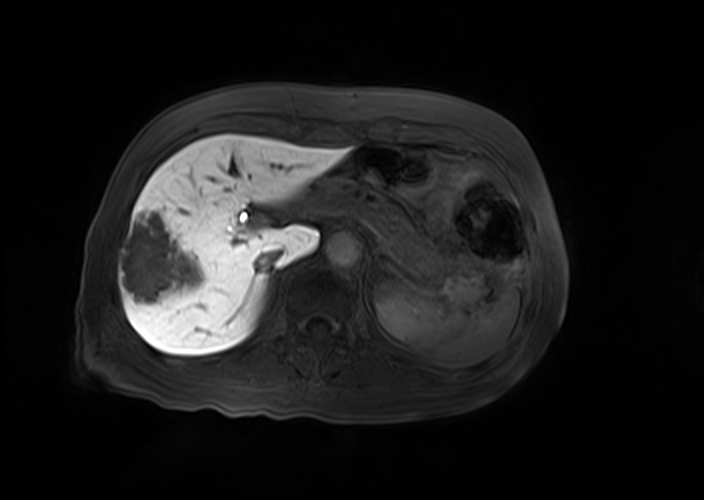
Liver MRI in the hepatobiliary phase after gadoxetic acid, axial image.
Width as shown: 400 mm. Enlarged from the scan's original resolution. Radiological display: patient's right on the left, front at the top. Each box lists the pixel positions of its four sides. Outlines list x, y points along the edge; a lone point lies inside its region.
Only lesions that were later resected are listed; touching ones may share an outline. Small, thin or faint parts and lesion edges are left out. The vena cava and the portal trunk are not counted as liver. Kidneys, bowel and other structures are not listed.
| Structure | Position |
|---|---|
| liver | outline (224, 134) (351, 149) (297, 193) (277, 201) (250, 199) (251, 205) (239, 212) (235, 225) (258, 238) (260, 228) (292, 224) (319, 232) (317, 247) (285, 267) (274, 265) (283, 249) (257, 254) (253, 273) (265, 276) (265, 291) (249, 335) (221, 351) (172, 355) (148, 343) (124, 313) (118, 289) (122, 236) (138, 196) (158, 168) (192, 142) |
| spleen | outline (512, 292) (517, 296) (517, 301) (505, 335) (469, 357) (452, 357) (446, 346) (449, 346) (452, 340) (487, 322) (498, 302) |
| liver lesion | outline (154, 210) (179, 249) (197, 262) (203, 279) (153, 303) (136, 303) (134, 294) (122, 285) (122, 256) (136, 216); 54 mm across on this slice; hypointense to the surrounding liver |